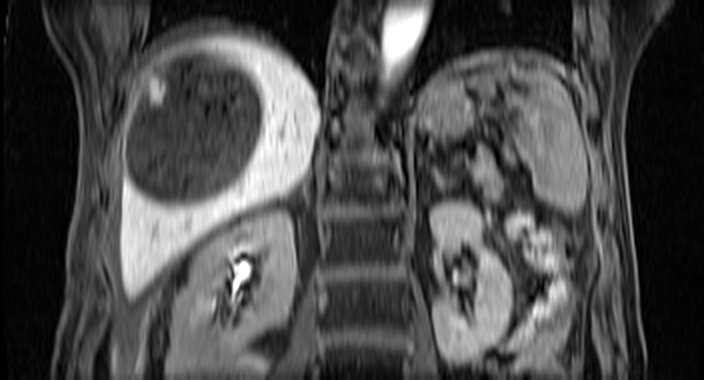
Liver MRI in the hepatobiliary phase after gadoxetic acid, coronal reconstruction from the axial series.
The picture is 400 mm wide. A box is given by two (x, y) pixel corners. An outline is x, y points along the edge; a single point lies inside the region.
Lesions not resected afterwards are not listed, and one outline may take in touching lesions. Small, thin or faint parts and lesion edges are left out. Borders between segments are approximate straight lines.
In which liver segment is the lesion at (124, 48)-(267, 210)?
Segment 7, partly also segment 6.
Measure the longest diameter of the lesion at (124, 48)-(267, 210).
About 101 mm.
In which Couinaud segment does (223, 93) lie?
Segment 7.
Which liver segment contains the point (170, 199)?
Segment 6.
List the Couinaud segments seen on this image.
Segments 6 and 7.
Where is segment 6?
Outline (124, 153) (309, 153) (309, 162) (301, 178) (297, 178) (284, 194) (275, 194) (272, 200) (260, 200) (258, 205) (247, 205) (244, 210) (229, 215) (226, 221) (217, 221) (182, 252) (168, 258) (136, 295) (129, 295) (120, 251).
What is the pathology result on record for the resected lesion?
Solitary necrotic nodules of the liver.